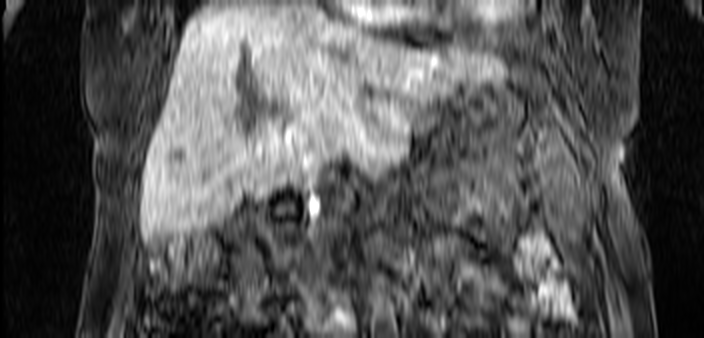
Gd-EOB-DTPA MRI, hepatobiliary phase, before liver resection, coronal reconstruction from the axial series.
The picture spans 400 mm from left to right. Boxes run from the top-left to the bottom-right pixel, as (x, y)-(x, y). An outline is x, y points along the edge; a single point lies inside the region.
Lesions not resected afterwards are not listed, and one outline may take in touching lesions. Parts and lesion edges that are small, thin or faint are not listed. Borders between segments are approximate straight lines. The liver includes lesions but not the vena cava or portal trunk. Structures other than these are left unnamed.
The liver lies at outline (226, 0) (308, 5) (327, 21) (354, 26) (363, 37) (400, 42) (407, 53) (492, 53) (507, 70) (507, 88) (453, 89) (435, 99) (430, 110) (415, 117) (407, 157) (380, 179) (359, 179) (346, 157) (331, 157) (315, 175) (314, 189) (279, 189) (268, 200) (246, 195) (228, 221) (145, 242) (144, 165) (166, 104) (170, 70) (190, 17). The spleen is seen at outline (546, 143) (561, 143) (567, 149) (571, 167) (577, 175) (579, 220) (574, 231) (560, 230) (544, 194) (542, 159).
No lesion that was later resected is cut by this slice.